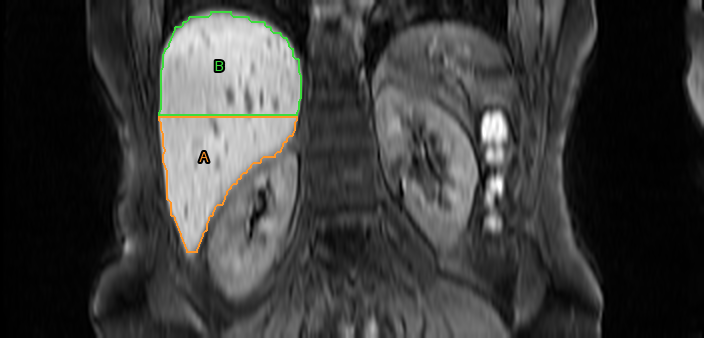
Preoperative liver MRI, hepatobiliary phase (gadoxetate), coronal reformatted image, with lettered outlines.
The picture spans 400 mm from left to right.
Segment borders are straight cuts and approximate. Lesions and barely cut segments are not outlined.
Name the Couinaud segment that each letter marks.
A: segment VI
B: segment VII